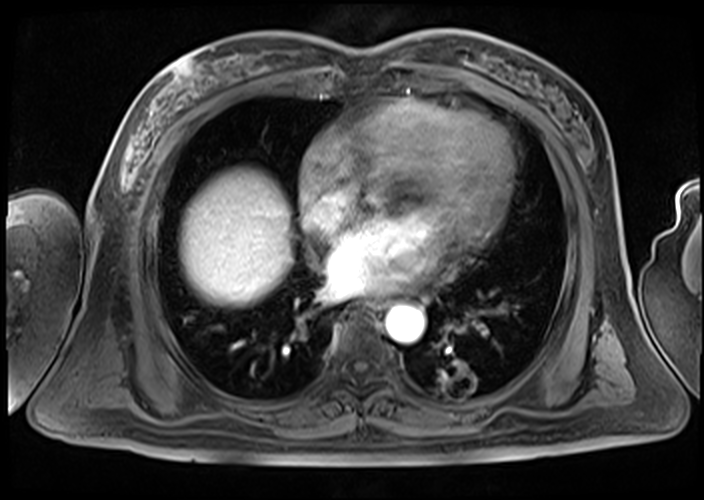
Gadoxetic acid (Gd-EOB-DTPA) enhanced liver MRI, hepatobiliary phase, transverse slice.
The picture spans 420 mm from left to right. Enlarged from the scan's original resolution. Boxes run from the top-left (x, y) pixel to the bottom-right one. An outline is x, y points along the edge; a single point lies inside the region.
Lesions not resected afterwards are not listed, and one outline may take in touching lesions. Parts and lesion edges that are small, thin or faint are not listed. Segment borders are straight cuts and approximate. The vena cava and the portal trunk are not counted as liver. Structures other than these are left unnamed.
The liver lies at outline 240,172 259,174 271,182 285,212 287,235 285,255 277,271 257,291 230,297 206,289 192,271 186,247 186,228 194,204 220,178 229,178.
No resected lesion lies on this slice.